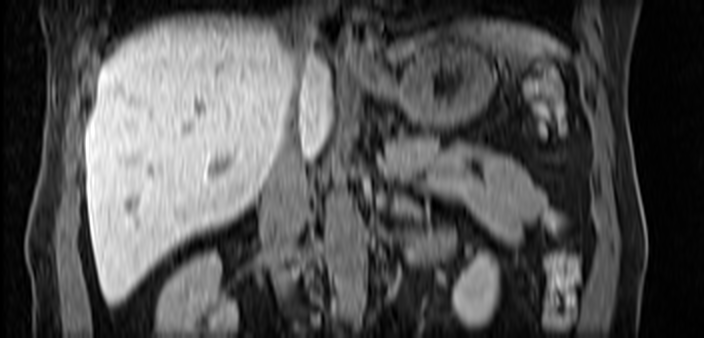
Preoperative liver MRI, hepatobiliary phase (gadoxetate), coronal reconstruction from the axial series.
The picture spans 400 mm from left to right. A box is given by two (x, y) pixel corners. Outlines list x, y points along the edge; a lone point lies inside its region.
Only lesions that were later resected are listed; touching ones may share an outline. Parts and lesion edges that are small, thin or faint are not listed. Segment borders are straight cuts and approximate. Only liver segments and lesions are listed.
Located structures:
- Segment I: outline (305, 53) (327, 59) (331, 91) (327, 135) (315, 157) (304, 157) (296, 130) (298, 107) (292, 90) (285, 117) (285, 135) (279, 151) (271, 158) (268, 133) (282, 104) (290, 75) (296, 72)
- Segment V: (86, 126)-(271, 305)
- Segment VIII: (90, 11)-(291, 126)